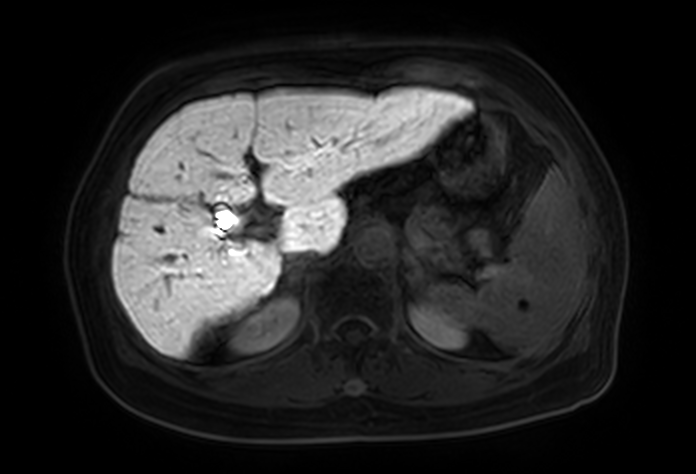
Liver MRI in the hepatobiliary phase after gadoxetic acid, axial image.
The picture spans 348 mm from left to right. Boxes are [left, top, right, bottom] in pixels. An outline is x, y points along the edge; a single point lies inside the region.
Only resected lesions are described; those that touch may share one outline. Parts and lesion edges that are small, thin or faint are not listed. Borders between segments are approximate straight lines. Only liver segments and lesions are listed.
Segment I lies at [280, 196, 345, 251]. Segment III lies at [252, 88, 475, 205]. Segment IV is seen at outline 234,94 249,94 255,100 255,139 241,154 241,161 257,186 257,193 241,205 214,201 152,139 160,126 186,104. Segment V is seen at outline 150,138 213,200 205,205 218,240 265,240 277,248 279,259 120,259 112,265 122,198 128,193 134,166. Segment VI occupies [112, 260, 279, 357].
No lesion that was later resected is cut by this slice.